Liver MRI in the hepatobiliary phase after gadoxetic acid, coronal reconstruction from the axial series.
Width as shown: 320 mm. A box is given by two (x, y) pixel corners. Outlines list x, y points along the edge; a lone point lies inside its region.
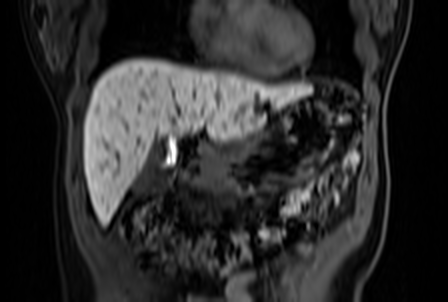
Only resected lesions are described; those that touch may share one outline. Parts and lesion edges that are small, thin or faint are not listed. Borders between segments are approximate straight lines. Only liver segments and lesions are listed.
Couinaud segment II is seen at (234, 92). Couinaud segment III is seen at (221, 123). Couinaud segment IV lies at (184, 97). Couinaud segment V lies at (115, 148). Couinaud segment VIII lies at (127, 90).